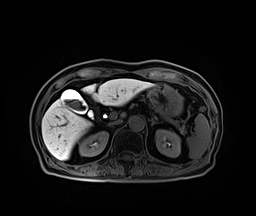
Hepatobiliary-phase MRI of the liver with Gd-EOB-DTPA, axial image.
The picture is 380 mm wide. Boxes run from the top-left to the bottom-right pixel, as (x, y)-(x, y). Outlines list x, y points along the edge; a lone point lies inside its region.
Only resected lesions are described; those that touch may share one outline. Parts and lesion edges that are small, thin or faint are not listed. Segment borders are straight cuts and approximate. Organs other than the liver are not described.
{"segment III": "(115, 92)", "segment IV": "(90, 89)", "segment V": "(57, 115)", "segment VI": "(59, 140)"}
No lesion that was later resected is cut by this slice.